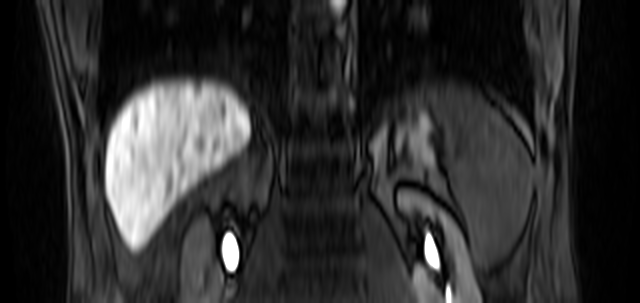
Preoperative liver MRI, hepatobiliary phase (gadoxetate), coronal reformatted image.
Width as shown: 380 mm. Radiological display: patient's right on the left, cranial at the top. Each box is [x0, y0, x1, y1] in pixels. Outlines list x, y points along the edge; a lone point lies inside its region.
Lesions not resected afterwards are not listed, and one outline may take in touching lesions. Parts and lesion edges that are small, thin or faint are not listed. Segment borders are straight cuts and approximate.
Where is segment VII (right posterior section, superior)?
Outline 155,81 212,81 215,86 226,86 247,112 247,120 120,120 124,107 136,92 144,91.
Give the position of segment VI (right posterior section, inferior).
Outline 117,121 248,121 249,135 241,150 226,156 216,171 201,176 175,198 149,233 147,241 134,251 124,241 106,195 106,152 112,127.
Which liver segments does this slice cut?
Segments VI and VII.
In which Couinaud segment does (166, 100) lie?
Segment VII (right posterior section, superior).
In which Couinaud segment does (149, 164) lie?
Segment VI (right posterior section, inferior).